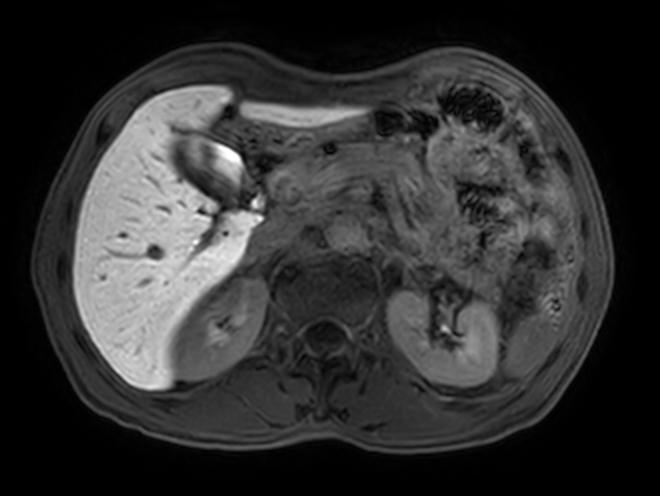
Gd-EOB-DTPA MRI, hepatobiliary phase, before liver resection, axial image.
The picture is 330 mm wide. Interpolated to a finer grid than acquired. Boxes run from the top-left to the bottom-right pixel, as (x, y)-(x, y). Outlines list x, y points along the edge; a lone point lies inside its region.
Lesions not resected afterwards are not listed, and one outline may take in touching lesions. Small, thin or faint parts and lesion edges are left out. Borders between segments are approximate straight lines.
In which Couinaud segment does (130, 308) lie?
S6.
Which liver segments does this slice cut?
S3, S4, S5 and S6.